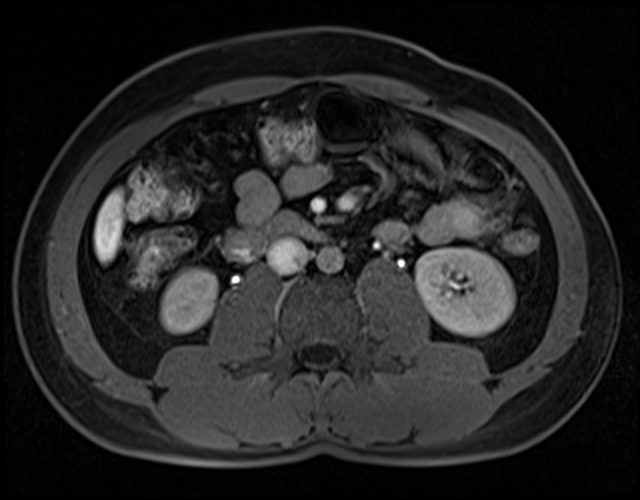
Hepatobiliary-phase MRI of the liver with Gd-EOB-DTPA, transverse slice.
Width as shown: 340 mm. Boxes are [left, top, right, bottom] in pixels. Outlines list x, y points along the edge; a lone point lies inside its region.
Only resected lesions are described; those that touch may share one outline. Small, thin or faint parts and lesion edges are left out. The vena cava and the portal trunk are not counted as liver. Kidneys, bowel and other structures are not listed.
The liver lies at [96, 192, 121, 259]. Right paraspinal musculature: [160, 378, 313, 443]. Left paraspinal musculature: [326, 372, 489, 443].
No resected lesion lies on this slice.